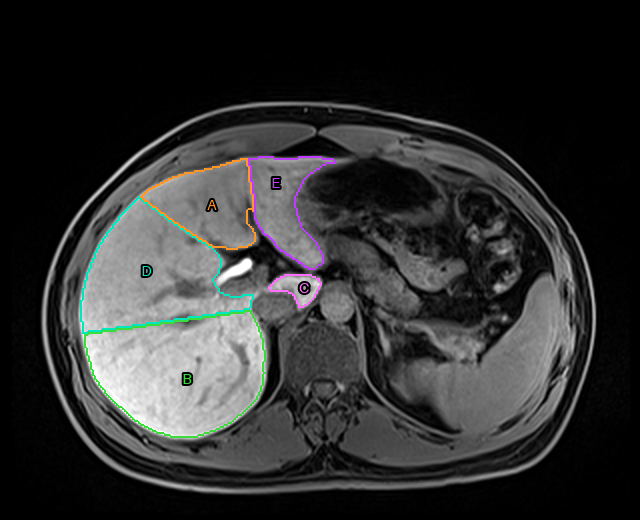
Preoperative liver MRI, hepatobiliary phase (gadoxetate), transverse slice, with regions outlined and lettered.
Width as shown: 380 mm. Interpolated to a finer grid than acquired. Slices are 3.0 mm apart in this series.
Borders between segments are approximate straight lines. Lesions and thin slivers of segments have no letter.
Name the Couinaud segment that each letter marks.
A: segment IV
B: segment VII
C: segment I
D: segment VIII
E: segment III